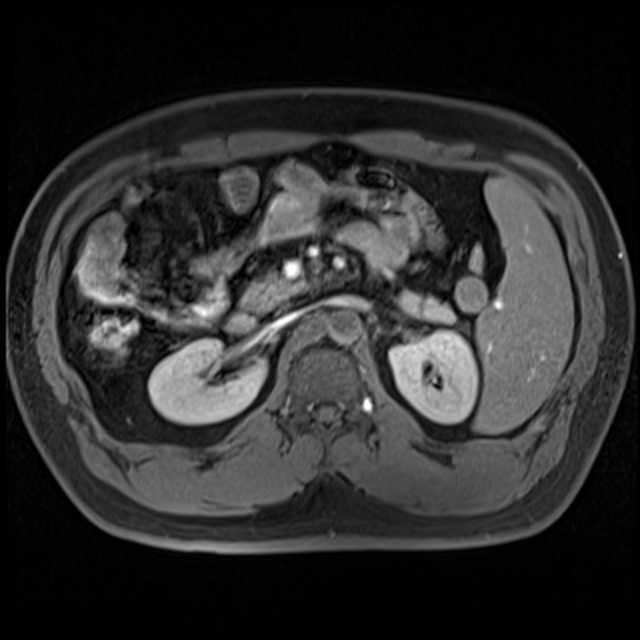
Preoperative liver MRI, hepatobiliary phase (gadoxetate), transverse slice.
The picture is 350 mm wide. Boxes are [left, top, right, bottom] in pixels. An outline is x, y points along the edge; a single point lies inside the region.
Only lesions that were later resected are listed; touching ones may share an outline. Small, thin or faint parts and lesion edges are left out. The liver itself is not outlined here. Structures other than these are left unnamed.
Located structures:
- Spleen: outline 492,176 513,182 555,236 571,292 571,345 553,385 523,423 482,433 474,429 474,420 486,393 486,364 476,330 500,297 508,263 500,228 484,199 484,184
- Right paraspinal muscle group (erector spinae): outline 268,428 290,446 308,436 317,444 313,479 303,491 294,491 283,501 258,505 255,513 247,515 194,515 160,511 122,491 126,474 144,462 181,460 196,470 209,470
- Left paraspinal muscle group (erector spinae): outline 378,434 389,434 401,440 422,458 448,470 453,470 458,456 464,454 509,452 519,456 527,466 533,485 515,501 481,515 410,513 366,493 334,465 334,450 344,438 367,444